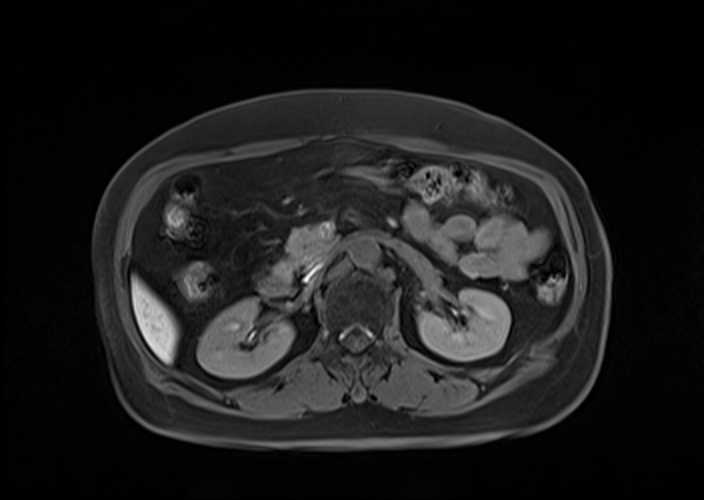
Liver MRI in the hepatobiliary phase after gadoxetic acid, axial image.
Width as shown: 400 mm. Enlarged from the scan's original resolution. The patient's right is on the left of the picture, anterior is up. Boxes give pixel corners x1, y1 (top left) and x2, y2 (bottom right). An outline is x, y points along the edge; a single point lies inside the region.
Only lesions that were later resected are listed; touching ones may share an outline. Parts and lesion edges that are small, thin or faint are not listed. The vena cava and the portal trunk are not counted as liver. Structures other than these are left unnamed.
The liver lies at outline 134,280 161,304 175,328 175,343 169,361 164,361 150,347 140,329 132,303. The right paraspinal muscle group (erector spinae) occupies outline 314,362 324,370 337,366 349,376 347,395 339,400 337,409 304,411 287,417 260,417 248,413 240,405 240,398 246,394 285,388 288,382 284,378 292,370. Left paraspinal muscle group (erector spinae): outline 394,358 409,360 423,368 432,384 469,380 473,395 461,407 451,411 446,409 443,413 418,413 413,407 384,407 366,387 364,376 376,366 389,372.
This slice passes through no resected lesion.